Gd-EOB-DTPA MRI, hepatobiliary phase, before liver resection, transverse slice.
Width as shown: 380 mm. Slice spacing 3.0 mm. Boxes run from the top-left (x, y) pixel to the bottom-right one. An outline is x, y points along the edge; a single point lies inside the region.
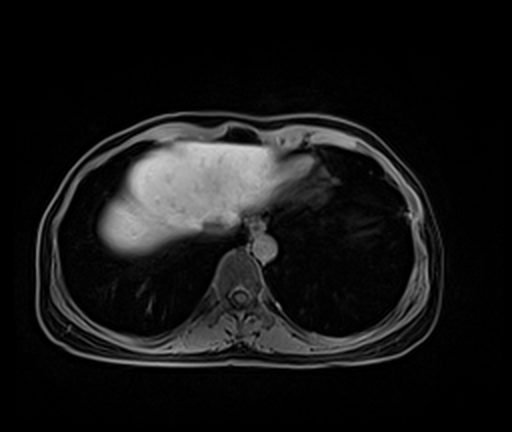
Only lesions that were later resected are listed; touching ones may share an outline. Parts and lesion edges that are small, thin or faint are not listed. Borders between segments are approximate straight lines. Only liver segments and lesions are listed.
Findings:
- S2: (246, 176)
- S4: (184, 175)
- S8: (140, 220)
No resected lesion lies on this slice.